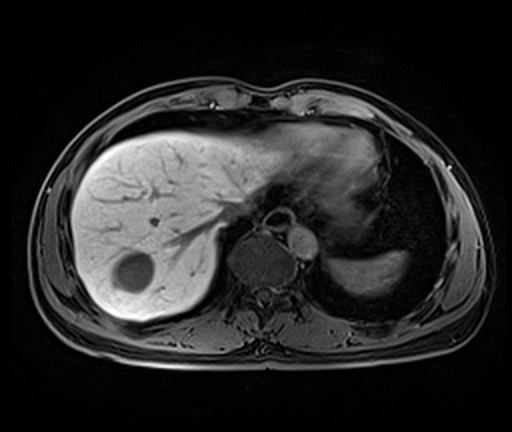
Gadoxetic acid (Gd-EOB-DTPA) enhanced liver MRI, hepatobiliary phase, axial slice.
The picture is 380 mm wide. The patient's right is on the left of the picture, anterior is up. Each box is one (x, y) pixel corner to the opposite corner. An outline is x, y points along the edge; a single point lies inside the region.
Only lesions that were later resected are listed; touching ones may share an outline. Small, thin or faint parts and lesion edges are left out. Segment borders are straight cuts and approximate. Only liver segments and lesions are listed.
{"segment II": "(238, 167)", "segment IV": "(178, 157)", "segment VII": "(172, 277)", "segment VIII": "(120, 210)", "focal liver lesion": "(112, 252) to (155, 293); in segment VII; longest diameter 38 mm here; darker than the surrounding parenchyma"}